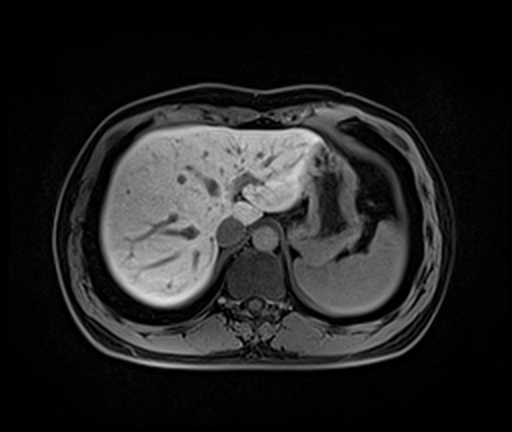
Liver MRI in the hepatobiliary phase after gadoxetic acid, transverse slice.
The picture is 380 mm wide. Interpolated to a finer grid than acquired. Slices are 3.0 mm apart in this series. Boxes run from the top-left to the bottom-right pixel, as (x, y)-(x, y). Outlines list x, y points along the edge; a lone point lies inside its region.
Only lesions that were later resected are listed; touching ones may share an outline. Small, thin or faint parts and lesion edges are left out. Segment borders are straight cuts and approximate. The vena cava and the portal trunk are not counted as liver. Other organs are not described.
{"liver": "outline (186, 126) (223, 126) (232, 130) (301, 128) (313, 132) (319, 143) (307, 164) (301, 193) (289, 207) (262, 211) (261, 217) (249, 225) (235, 217) (226, 217) (215, 230) (217, 255) (205, 285) (179, 303) (154, 305) (132, 295) (114, 277) (102, 247) (102, 212) (112, 176) (122, 156) (150, 132)", "spleen": "outline (380, 220) (391, 220) (403, 234) (403, 275) (393, 293) (379, 307) (374, 307) (361, 315) (336, 315) (316, 305) (298, 287) (292, 264) (296, 260) (301, 260) (312, 268) (331, 270) (352, 254) (367, 254) (368, 242) (374, 237)"}
No lesion that was later resected is cut by this slice.